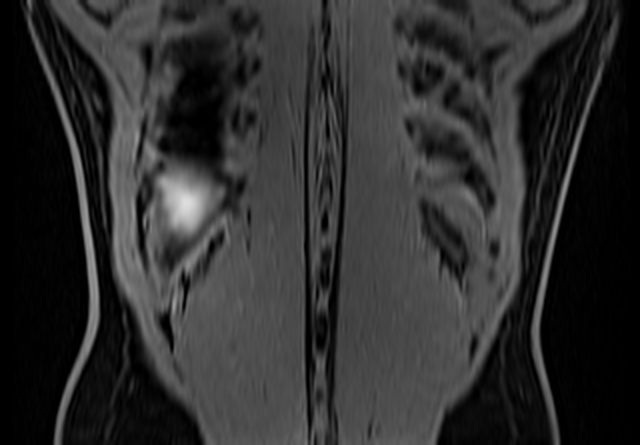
Gd-EOB-DTPA MRI, hepatobiliary phase, before liver resection, coronal reformatted image.
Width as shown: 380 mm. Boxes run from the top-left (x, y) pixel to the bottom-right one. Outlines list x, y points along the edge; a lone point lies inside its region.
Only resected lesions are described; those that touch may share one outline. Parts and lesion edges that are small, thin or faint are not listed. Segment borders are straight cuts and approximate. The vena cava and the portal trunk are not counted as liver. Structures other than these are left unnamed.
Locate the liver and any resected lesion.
Liver: (186, 203).
This slice passes through no resected lesion.